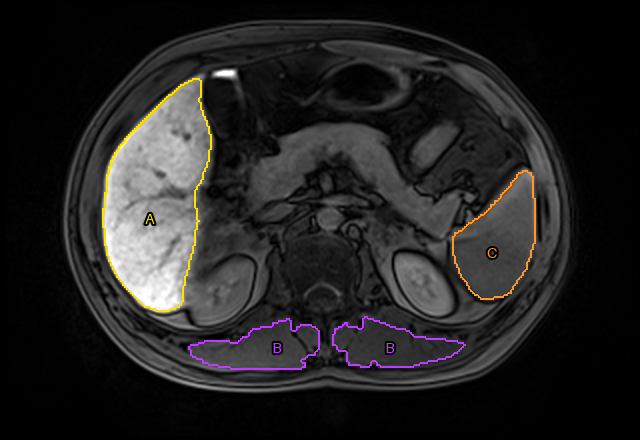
Gd-EOB-DTPA MRI, hepatobiliary phase, before liver resection, axial slice, with lettered outlines.
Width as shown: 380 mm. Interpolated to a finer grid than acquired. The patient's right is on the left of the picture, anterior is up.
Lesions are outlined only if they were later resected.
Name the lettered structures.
A: liver
B: back muscle group (paraspinal)
C: spleen